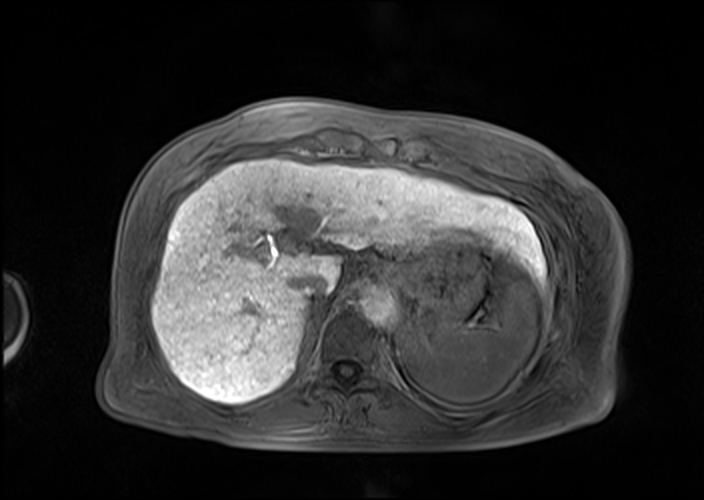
Gadoxetic acid (Gd-EOB-DTPA) enhanced liver MRI, hepatobiliary phase, axial slice.
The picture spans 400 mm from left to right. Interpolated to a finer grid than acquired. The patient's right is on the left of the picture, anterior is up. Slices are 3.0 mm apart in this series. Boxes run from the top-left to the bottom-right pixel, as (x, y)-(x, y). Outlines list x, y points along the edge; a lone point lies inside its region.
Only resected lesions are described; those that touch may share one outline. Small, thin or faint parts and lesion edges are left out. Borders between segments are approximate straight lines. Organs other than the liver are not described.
S1 lies at (323, 266). S2 is seen at (360, 207). S4 is seen at (260, 193). S7 is seen at (238, 346). S8 is seen at (208, 253).